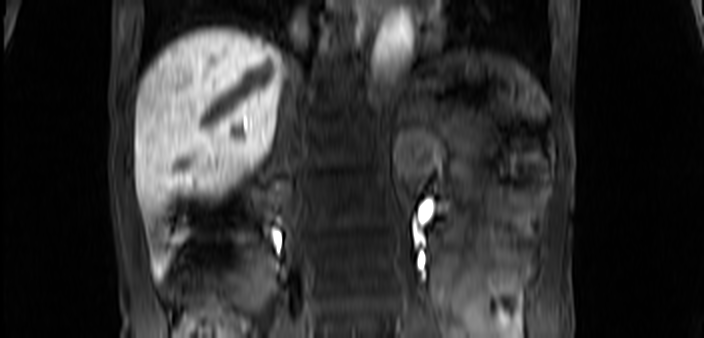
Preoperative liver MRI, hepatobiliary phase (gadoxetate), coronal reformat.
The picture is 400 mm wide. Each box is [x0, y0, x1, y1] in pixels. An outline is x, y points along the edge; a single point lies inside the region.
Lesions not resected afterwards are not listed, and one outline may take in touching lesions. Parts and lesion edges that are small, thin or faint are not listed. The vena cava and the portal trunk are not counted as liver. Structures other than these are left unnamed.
The liver is seen at outline 203,26 230,26 233,32 256,37 261,48 280,53 287,70 285,88 262,163 243,168 227,194 173,196 173,215 167,220 176,222 183,236 175,244 161,283 155,284 136,194 134,107 138,80 164,48 191,32 200,32.